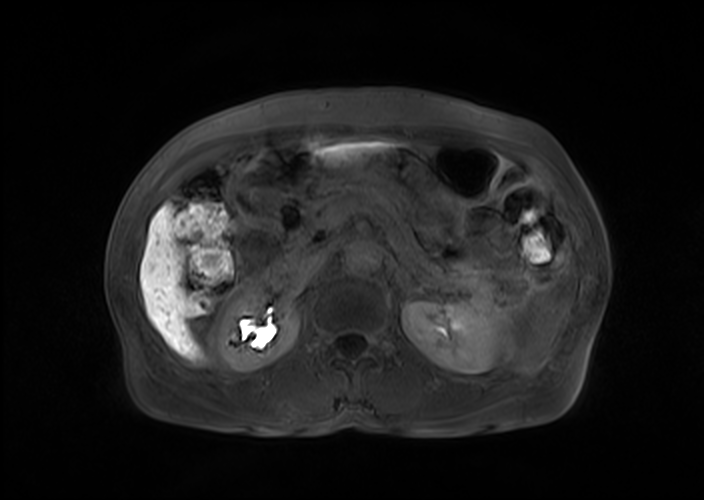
Gd-EOB-DTPA MRI, hepatobiliary phase, before liver resection, transverse slice.
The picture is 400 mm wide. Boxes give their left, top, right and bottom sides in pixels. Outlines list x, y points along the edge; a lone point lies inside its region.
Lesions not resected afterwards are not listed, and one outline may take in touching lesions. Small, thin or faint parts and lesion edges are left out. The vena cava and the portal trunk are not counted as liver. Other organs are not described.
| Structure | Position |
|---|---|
| liver | outline (168, 202) (183, 294) (183, 319) (195, 347) (201, 352) (201, 357) (195, 359) (184, 357) (166, 343) (146, 313) (142, 293) (140, 262) (144, 259) (146, 236) (154, 214) and box left=316, top=142, right=391, bottom=155 |
| spleen | left=528, top=294, right=561, bottom=341 |
| right paraspinal muscle group | (310, 392) |
| left paraspinal muscle group | (404, 391) |
No resected lesion lies on this slice.